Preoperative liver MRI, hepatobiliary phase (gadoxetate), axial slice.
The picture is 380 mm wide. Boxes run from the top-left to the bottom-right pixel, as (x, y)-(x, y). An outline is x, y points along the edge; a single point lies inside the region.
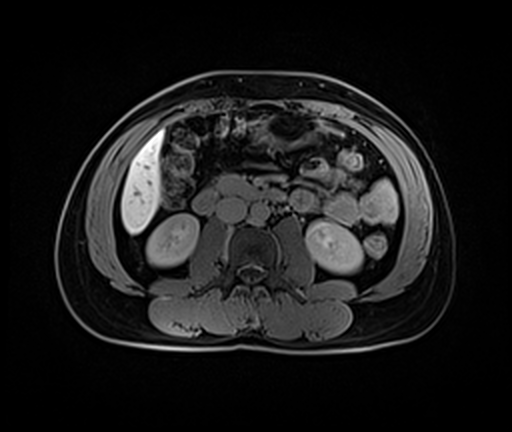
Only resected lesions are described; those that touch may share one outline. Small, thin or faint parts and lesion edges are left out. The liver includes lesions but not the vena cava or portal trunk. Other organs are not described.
The liver occupies outline (156, 134) (161, 134) (157, 152) (157, 205) (147, 225) (137, 233) (130, 233) (122, 219) (122, 194) (126, 187) (126, 178) (138, 152). The right paraspinal musculature is seen at outline (214, 288) (219, 290) (219, 299) (222, 302) (228, 298) (241, 298) (245, 302) (247, 327) (240, 327) (235, 333) (210, 333) (207, 329) (202, 329) (197, 335) (178, 335) (164, 331) (152, 323) (152, 300) (199, 302). The left paraspinal musculature lies at outline (284, 292) (287, 292) (292, 302) (345, 302) (351, 308) (351, 321) (341, 331) (331, 335) (270, 335) (256, 311) (256, 304) (262, 298) (272, 304) (279, 304).
No lesion that was later resected is cut by this slice.